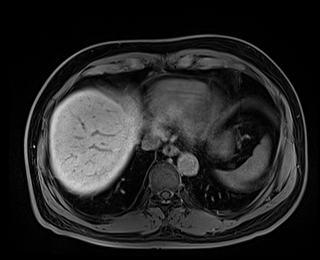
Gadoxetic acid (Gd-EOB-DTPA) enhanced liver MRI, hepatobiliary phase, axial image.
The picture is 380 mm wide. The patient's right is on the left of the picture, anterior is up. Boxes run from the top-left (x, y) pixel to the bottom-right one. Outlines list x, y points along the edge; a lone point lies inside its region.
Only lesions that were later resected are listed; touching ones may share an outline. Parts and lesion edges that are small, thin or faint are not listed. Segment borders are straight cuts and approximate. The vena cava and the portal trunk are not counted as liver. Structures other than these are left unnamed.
Findings:
- Liver: outline 89,89 96,90 115,100 119,98 127,98 131,100 136,107 138,127 127,158 116,175 103,188 87,193 81,193 68,188 57,175 51,155 50,130 53,114 56,109 72,94
- Spleen: outline 265,136 269,138 270,142 269,159 265,169 255,179 246,181 240,186 233,186 225,183 218,176 215,170 234,171 253,155 254,148 261,143 261,140